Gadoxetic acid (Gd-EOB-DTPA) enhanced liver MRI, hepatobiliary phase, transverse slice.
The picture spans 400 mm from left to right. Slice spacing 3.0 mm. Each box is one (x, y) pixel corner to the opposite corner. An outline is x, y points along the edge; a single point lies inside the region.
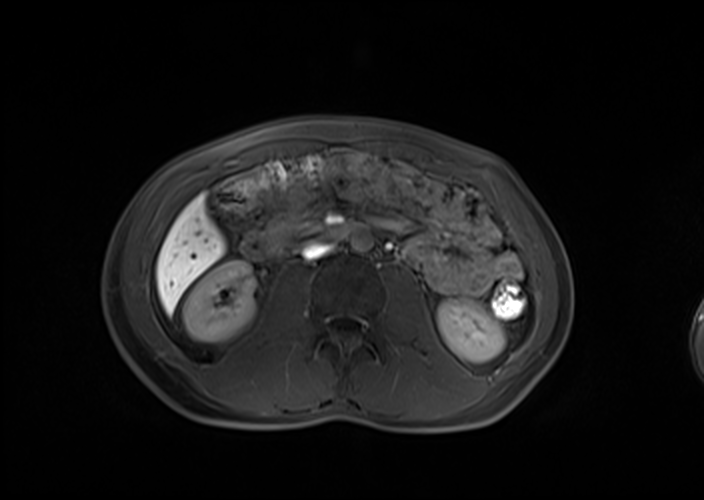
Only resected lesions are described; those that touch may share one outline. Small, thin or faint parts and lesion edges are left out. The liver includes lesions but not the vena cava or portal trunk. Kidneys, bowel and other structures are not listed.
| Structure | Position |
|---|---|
| liver | outline 202,190 207,192 205,211 223,238 225,251 185,290 177,307 173,308 173,319 170,319 158,297 158,254 170,226 |
| right paraspinal musculature | outline 292,350 299,350 304,360 325,358 331,362 335,391 315,407 262,409 238,405 216,397 200,379 200,368 204,364 |
| left paraspinal musculature | outline 390,356 407,358 426,370 473,376 474,380 485,382 485,389 467,405 431,415 390,415 364,409 354,397 354,384 350,383 352,372 362,360 387,360 |